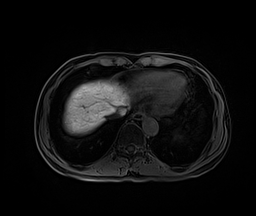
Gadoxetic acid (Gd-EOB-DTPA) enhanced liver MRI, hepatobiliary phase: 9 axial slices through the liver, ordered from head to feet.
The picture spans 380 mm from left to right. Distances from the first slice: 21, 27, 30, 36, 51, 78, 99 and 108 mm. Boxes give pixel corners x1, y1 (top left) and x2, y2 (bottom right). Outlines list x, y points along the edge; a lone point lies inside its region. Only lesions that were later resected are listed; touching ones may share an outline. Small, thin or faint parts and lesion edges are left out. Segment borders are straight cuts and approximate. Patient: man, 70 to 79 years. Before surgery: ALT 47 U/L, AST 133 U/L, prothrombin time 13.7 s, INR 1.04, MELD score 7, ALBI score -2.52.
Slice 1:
Shows segments II, IV, VII and VIII.
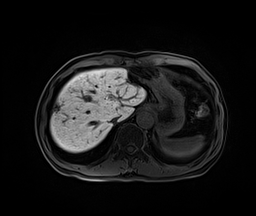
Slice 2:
Shows segments I, II, IV, VII and VIII. Focal liver lesion 1 at x1=53 y1=102 x2=60 y2=114, lying in segment VIII, longest diameter 18 mm here, hypointense relative to the liver. Focal liver lesion 2 at x1=84 y1=95 x2=91 y2=102, lying in segment VIII, extending into segment IV, measuring 13 mm on this slice, hypointense relative to the liver.
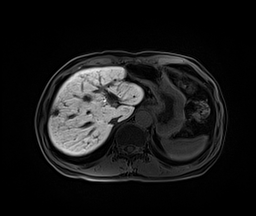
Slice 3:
Shows segments I, III, IV, VII and VIII. Focal liver lesion 1 at x1=51 y1=108 x2=59 y2=117, lying in segment VIII, longest diameter 16 mm here, hypointense relative to the liver. Focal liver lesion 2 at x1=83 y1=93 x2=92 y2=102, located in segments IV and VIII, measuring 16 mm on this slice, hypointense to the surrounding liver.
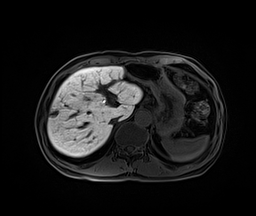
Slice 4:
Shows segments I, III, IV, VII and VIII. Focal liver lesion 1 at x1=49 y1=108 x2=59 y2=118, lying in segment VIII, measuring 19 mm on this slice, hypointense to the surrounding liver. Focal liver lesion 2 at x1=83 y1=95 x2=90 y2=100, located in segment VIII with extension into segment IV, longest diameter 12 mm here, hypointense to the surrounding liver.
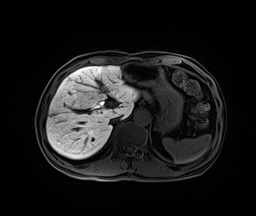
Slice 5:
Shows segments I, III, IV, VII and VIII. Focal liver lesion 1 at x1=48 y1=112 x2=57 y2=118, lying in segment VIII, 16 mm across on this slice, darker than the surrounding parenchyma.
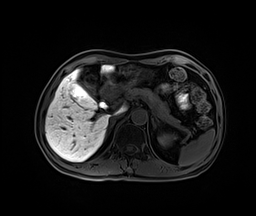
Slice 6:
Shows segments I, III, IV, V and VI.
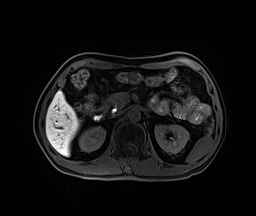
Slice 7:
Shows segments V and VI.
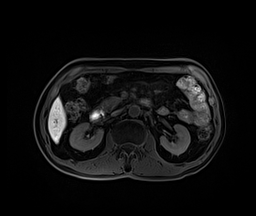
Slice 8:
Shows the liver.
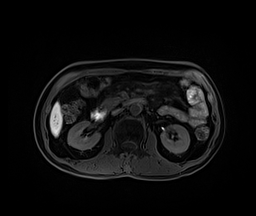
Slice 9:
Shows the liver.
Overall: focal liver lesion 1 in segment VIII, up to 20 mm across; focal liver lesion 2 in segments IV and VIII, up to 16 mm across; later resected. Histology of the resected specimen: hepatic metastasis. Pathology of the surrounding liver: hepatitis.
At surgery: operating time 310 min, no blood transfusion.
No post-hepatectomy liver failure of grade B or C was recorded.